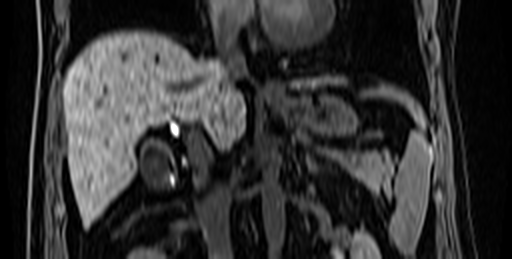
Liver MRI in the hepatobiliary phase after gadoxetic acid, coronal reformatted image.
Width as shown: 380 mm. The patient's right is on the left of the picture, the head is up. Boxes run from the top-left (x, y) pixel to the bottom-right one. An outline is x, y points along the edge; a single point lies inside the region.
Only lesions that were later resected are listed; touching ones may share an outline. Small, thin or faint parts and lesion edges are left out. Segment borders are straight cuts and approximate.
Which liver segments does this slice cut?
Segments I, II, IV, V and VIII.
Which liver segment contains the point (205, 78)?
Segment IV (left medial section).
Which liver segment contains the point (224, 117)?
Segment I (caudate lobe).
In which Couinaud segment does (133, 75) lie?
Segment VIII (right anterior section, superior).